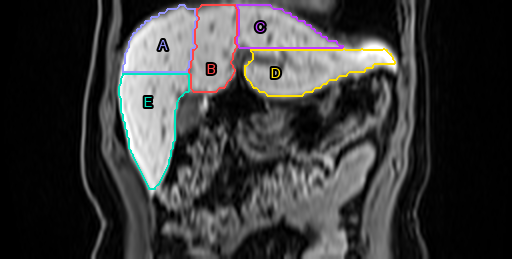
Gadoxetic acid (Gd-EOB-DTPA) enhanced liver MRI, hepatobiliary phase, coronal reformatted image, with lettered outlines.
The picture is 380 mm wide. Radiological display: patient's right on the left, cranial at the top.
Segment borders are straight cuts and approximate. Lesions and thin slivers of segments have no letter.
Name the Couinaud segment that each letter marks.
A: segment VIII
B: segment IV
C: segment II
D: segment III
E: segment V